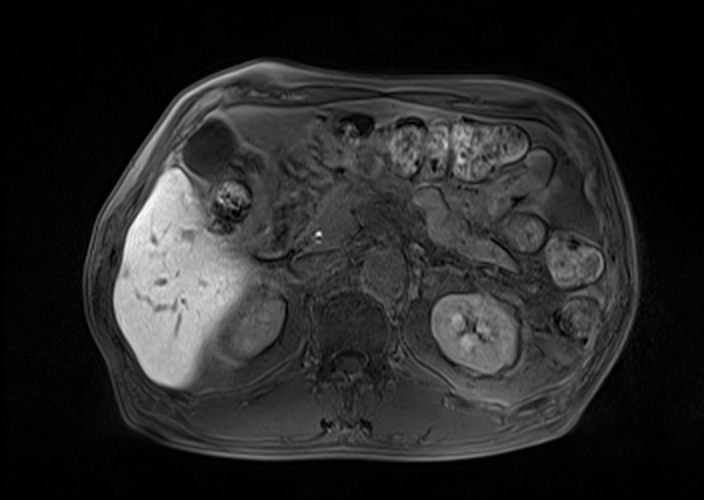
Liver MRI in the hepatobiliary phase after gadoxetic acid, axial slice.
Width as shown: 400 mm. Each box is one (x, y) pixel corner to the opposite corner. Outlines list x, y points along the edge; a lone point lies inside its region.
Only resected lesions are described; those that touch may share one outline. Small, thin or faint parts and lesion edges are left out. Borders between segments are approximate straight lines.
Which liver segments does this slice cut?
Segments V and VI.
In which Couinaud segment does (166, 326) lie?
Segment VI (right posterior section, inferior).
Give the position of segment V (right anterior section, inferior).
Outline 168,168 179,168 187,176 199,231 222,256 247,268 243,283 116,285 128,228 144,207 160,174.
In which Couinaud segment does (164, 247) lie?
Segment V (right anterior section, inferior).